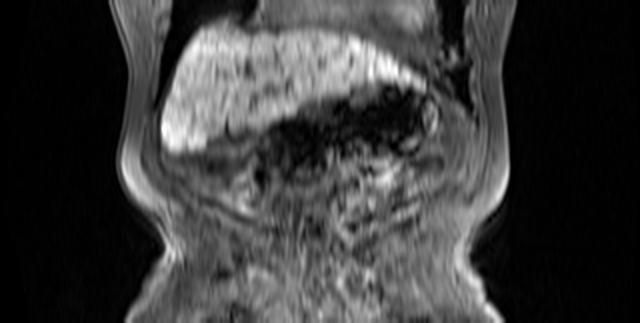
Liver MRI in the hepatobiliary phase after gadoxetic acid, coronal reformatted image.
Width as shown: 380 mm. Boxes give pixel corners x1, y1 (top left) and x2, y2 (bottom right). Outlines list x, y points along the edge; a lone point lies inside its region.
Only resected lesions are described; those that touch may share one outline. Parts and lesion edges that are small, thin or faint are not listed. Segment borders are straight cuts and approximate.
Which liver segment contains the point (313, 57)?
S2.
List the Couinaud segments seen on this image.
S2, S3 and S4.